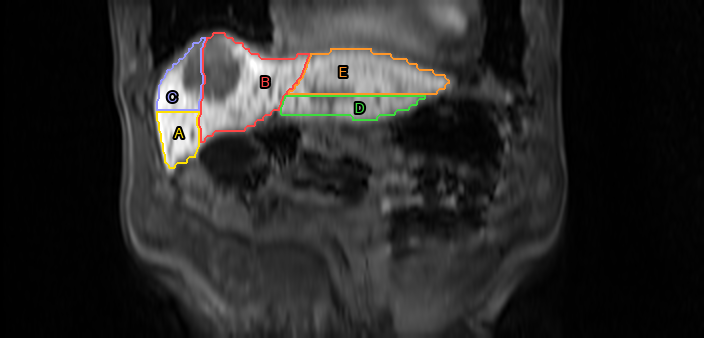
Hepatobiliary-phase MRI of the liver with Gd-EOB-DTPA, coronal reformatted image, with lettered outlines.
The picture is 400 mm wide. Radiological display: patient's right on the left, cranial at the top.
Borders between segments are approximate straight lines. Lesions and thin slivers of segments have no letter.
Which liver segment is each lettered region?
A: Couinaud segment V
B: Couinaud segment IV
C: Couinaud segment VIII
D: Couinaud segment III
E: Couinaud segment II